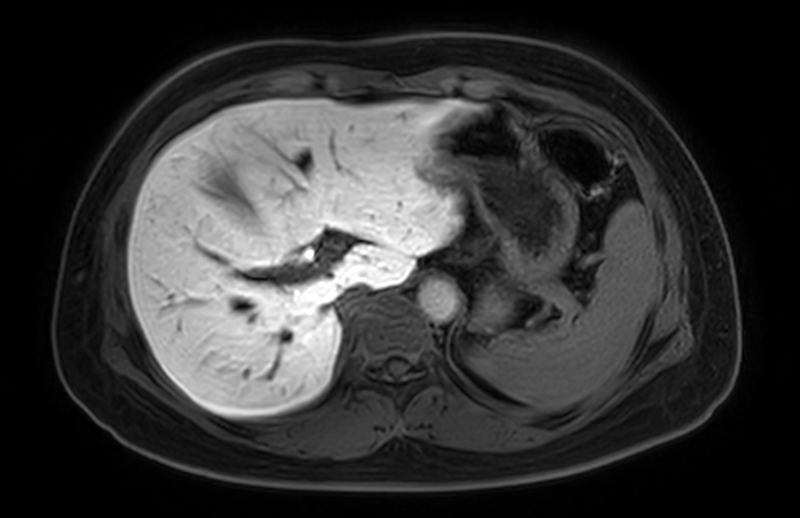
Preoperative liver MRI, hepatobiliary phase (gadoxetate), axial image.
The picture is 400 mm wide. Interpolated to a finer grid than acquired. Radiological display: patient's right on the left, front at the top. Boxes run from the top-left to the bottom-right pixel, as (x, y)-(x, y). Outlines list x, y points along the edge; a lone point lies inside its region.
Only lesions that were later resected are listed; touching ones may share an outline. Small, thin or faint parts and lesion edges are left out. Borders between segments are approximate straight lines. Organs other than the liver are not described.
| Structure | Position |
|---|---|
| S1 | (374, 265) |
| S3 | (383, 171) |
| S4 | (248, 155) |
| S5 | (189, 250) |
| S6 | (262, 358) |
| focal liver lesion | (414, 150)-(461, 195); lying in S3; longest diameter 26 mm here; hypointense relative to the liver |